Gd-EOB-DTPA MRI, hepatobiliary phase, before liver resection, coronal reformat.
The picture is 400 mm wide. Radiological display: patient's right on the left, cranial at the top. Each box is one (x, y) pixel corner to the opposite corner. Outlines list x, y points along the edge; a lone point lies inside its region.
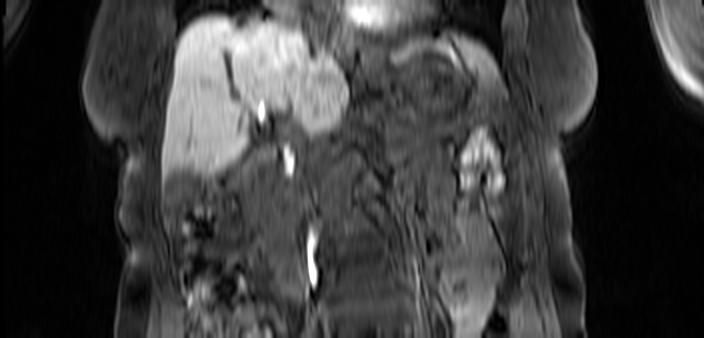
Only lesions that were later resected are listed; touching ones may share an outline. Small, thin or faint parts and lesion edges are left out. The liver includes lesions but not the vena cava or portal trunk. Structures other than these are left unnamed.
The liver is seen at outline 205,16 224,16 237,32 300,32 311,58 333,54 347,85 347,104 332,131 307,131 290,110 253,115 255,130 247,138 251,146 234,163 223,165 223,172 205,186 202,200 189,200 184,216 167,221 160,143 172,59 182,33. The focal liver lesion is seen at outline 169,164 196,164 203,175 199,180 199,199 189,200 185,215 176,216 174,221 167,221 164,215 164,175, longest diameter 36 mm here, darker than the surrounding parenchyma.